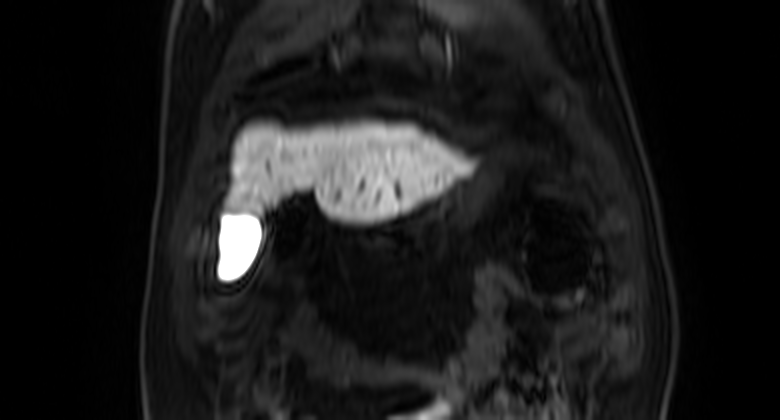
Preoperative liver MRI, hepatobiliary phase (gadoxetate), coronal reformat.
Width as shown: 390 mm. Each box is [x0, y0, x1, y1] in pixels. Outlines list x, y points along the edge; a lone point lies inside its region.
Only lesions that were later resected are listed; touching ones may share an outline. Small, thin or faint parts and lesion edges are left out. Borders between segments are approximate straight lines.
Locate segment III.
Outline 317,140 436,140 447,152 466,152 473,170 466,179 453,179 436,203 423,203 424,211 351,227 327,219 312,198 320,182 314,170.
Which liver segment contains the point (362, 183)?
Segment III.
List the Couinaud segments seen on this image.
Segments II, III and IV.